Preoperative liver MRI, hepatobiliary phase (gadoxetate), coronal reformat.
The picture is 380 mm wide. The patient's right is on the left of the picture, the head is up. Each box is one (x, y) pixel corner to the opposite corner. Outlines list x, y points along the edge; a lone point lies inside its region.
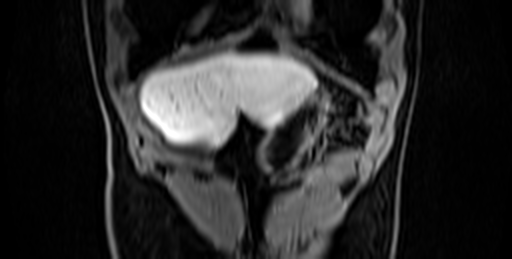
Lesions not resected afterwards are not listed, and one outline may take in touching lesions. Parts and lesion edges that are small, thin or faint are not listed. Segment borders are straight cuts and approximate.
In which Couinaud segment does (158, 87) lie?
Segment VIII (right anterior section, superior).
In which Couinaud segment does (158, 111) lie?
Segment V (right anterior section, inferior).
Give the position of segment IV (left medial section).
(170, 53) to (239, 145).
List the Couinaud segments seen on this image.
Segments II, III, IV, V and VIII.
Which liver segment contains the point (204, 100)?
Segment IV (left medial section).